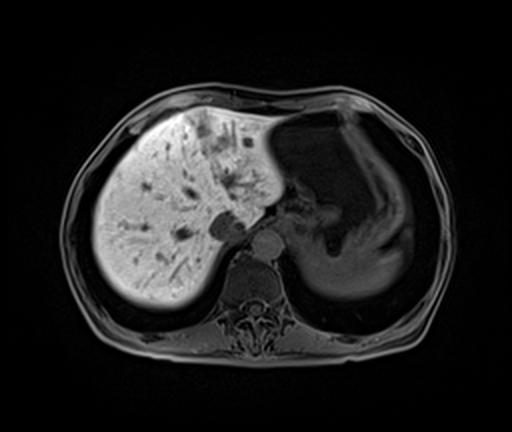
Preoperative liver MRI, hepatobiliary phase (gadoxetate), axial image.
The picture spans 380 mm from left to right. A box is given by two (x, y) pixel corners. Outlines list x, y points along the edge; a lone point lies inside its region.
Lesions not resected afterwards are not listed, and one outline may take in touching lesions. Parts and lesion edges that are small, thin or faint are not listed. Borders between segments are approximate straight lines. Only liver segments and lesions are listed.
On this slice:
- Segment I (caudate lobe): outline (230, 202) (243, 202) (244, 204) (251, 204) (252, 206) (259, 208) (263, 212) (263, 215) (257, 219) (254, 219) (246, 229) (235, 213) (226, 211) (230, 205)
- Segment II (left lateral section, superior): outline (200, 106) (225, 108) (236, 114) (279, 116) (265, 138) (265, 147) (277, 166) (277, 173) (283, 184) (283, 191) (275, 203) (256, 207) (243, 201) (230, 201) (225, 211) (216, 211) (208, 203)
- Segment IV (left medial section): outline (196, 106) (201, 108) (205, 195) (207, 203) (217, 213) (132, 145) (158, 122) (167, 120) (186, 108)
- Segment VII (right posterior section, superior): outline (200, 228) (209, 228) (211, 235) (219, 240) (219, 247) (201, 287) (189, 299) (175, 307) (150, 307) (128, 299) (108, 281) (96, 255) (98, 250)
- Segment VIII (right anterior section, superior): outline (130, 146) (135, 146) (209, 206) (215, 212) (211, 225) (94, 251) (94, 202) (98, 190)
- Focal liver lesion: outline (200, 124) (205, 124) (209, 128) (209, 133) (205, 137) (200, 137) (196, 133) (196, 130) (198, 129) (198, 126); 11 mm across on this slice; hypointense to the surrounding liver